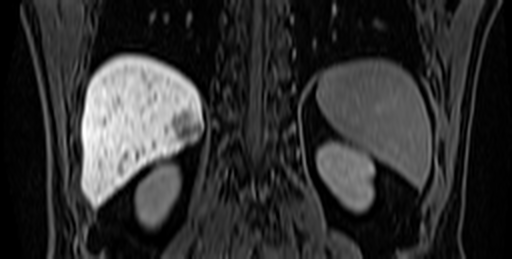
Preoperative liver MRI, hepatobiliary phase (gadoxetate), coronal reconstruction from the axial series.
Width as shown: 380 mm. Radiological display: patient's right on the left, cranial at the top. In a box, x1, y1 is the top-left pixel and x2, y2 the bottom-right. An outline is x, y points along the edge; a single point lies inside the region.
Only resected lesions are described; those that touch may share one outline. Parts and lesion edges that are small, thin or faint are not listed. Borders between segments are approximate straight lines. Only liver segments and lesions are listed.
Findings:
- Segment VI (right posterior section, inferior): outline 86,97 198,97 203,132 196,141 186,141 174,153 166,153 164,157 155,157 152,161 147,161 105,201 101,201 99,205 92,205 82,189 82,118 86,108
- Segment VII (right posterior section, superior): outline 114,57 149,57 151,61 159,61 161,65 175,69 184,77 193,86 197,96 86,96 88,86 98,69
- Liver lesion: outline 183,109 190,109 191,112 195,114 195,120 201,122 201,128 203,132 199,134 196,141 175,141 174,140 174,130 170,122 174,114 181,113; in segment VI; measuring 26 mm on this slice; hypointense to the surrounding liver